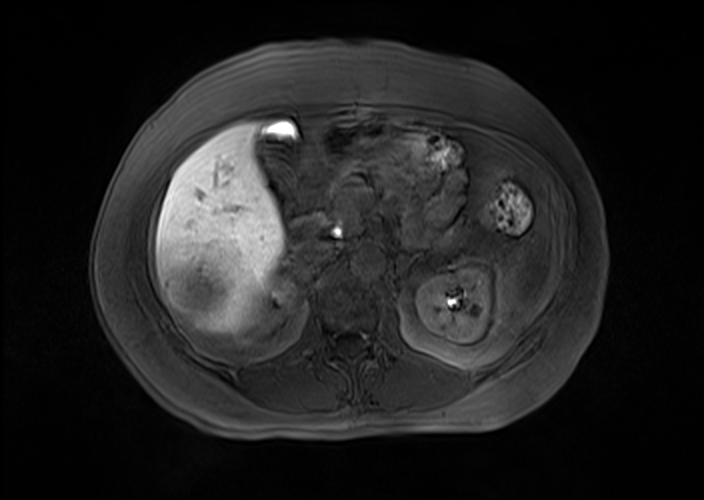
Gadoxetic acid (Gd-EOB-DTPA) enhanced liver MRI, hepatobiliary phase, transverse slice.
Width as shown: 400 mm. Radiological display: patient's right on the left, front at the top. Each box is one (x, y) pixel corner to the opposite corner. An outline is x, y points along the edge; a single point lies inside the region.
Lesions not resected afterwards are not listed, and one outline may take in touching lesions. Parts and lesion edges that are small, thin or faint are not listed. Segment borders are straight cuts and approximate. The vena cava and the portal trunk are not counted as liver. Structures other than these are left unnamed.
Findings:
- Liver: outline 246,124 251,126 253,167 281,218 281,247 239,317 227,327 206,327 188,319 168,303 156,273 154,230 164,192 180,164 214,134
- Spleen: outline 536,250 545,252 547,271 535,295 528,297 524,295 520,285 520,272 528,256 531,256 532,252
- Right back muscle group (paraspinal): (290, 388)
- Left back muscle group (paraspinal): outline 392,362 413,362 428,368 443,366 450,372 461,372 465,379 461,387 439,405 378,405 362,389 362,374 368,368 385,370
- Lesion: outline 198,270 211,270 225,282 225,301 217,309 196,311 182,305 172,295 172,290 186,274; located in segment 6; measuring 31 mm on this slice; hypointense to the surrounding liver